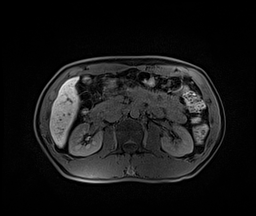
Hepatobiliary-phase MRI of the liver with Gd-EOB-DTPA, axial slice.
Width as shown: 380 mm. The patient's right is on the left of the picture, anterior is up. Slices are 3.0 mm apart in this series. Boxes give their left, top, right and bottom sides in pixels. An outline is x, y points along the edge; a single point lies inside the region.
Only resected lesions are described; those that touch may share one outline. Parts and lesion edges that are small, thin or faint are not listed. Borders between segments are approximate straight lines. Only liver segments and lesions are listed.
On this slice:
- Segment V: left=51, top=78, right=77, bottom=117
- Segment VI: left=50, top=117, right=73, bottom=146